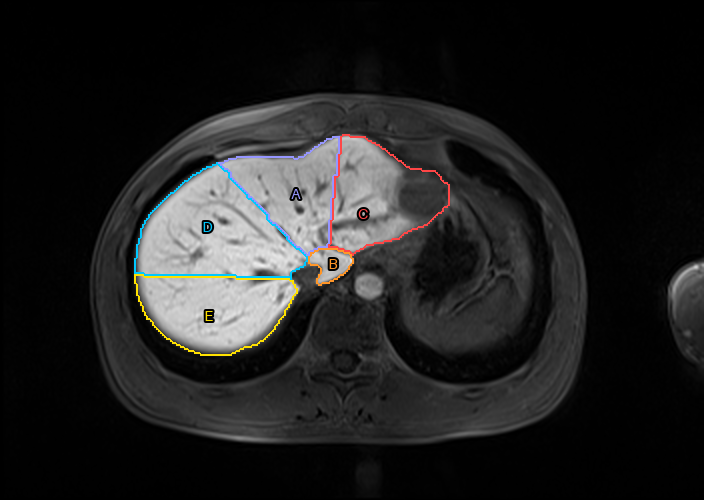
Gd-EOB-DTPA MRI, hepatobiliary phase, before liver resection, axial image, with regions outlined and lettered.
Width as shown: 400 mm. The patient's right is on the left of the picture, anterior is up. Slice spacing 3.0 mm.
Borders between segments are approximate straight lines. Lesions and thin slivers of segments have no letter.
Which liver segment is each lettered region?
A: segment IV (left medial section)
B: segment I (caudate lobe)
C: segment II (left lateral section, superior)
D: segment VIII (right anterior section, superior)
E: segment VII (right posterior section, superior)